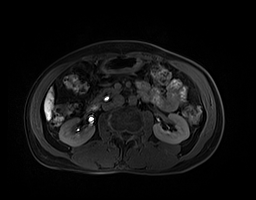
Preoperative liver MRI, hepatobiliary phase (gadoxetate), axial image.
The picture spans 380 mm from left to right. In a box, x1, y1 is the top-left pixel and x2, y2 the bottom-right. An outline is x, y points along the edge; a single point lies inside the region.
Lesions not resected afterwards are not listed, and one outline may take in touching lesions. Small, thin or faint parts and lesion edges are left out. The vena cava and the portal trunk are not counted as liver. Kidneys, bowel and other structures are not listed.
The liver lies at outline 50,89 51,89 52,100 51,101 51,105 50,106 50,114 49,115 49,118 48,119 47,118 47,116 46,115 46,113 45,112 45,107 44,106 44,105 45,104 45,99 46,98 47,94 50,90. The right paraspinal musculature lies at outline 109,144 115,144 119,151 117,162 114,166 100,165 98,167 85,167 76,163 73,160 74,153 81,152 83,150 94,145 104,145 108,150. The left paraspinal musculature lies at outline 144,145 158,146 161,148 169,150 178,155 179,158 177,161 174,162 172,165 164,168 148,169 143,166 131,165 127,159 127,151 130,148 135,148 139,151.
No resected lesion lies on this slice.